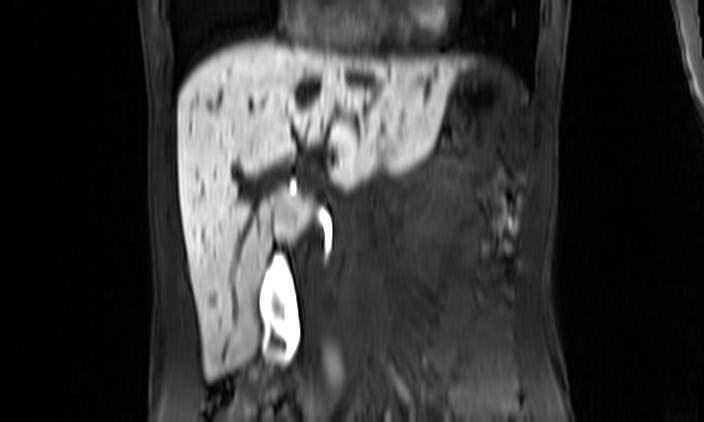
Liver MRI in the hepatobiliary phase after gadoxetic acid, coronal reformat.
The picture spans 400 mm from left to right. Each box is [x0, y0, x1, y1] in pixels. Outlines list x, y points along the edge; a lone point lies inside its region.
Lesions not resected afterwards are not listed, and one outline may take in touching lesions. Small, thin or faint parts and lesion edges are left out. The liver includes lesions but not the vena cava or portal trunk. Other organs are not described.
{"liver": "outline 233,42 280,42 295,53 340,53 343,58 466,53 475,61 453,75 441,130 424,163 404,178 361,178 350,194 323,184 313,196 317,204 305,212 307,230 292,242 271,244 257,291 259,352 246,363 221,368 220,379 205,379 180,214 174,96 209,53"}
No lesion that was later resected is cut by this slice.